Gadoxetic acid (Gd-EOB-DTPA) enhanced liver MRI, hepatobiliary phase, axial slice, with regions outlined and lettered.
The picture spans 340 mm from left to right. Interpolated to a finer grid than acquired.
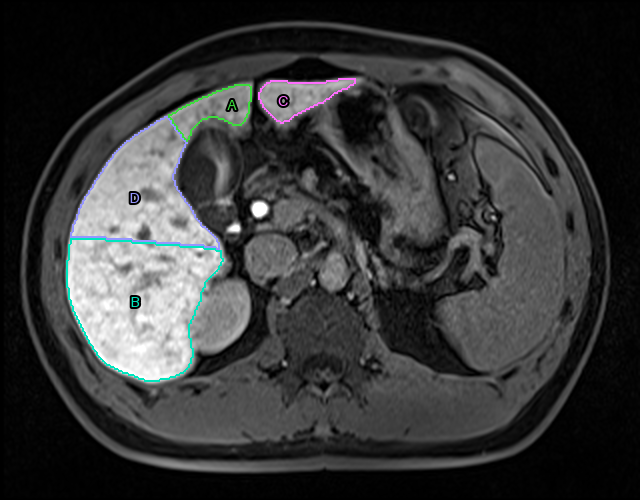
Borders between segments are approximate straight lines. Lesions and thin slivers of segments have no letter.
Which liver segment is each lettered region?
A: Couinaud segment IV
B: Couinaud segment VI
C: Couinaud segment III
D: Couinaud segment V